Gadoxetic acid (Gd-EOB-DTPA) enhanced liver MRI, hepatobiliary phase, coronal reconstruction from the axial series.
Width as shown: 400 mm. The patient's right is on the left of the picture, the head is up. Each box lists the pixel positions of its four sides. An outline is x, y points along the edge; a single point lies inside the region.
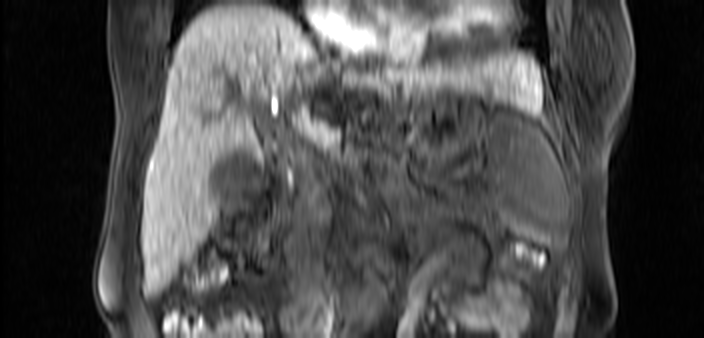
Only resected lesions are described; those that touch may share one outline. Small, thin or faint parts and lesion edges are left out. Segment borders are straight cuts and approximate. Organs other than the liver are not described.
Segment I is seen at outline (305, 106) (312, 121) (324, 121) (327, 127) (332, 127) (337, 133) (337, 141) (334, 147) (319, 147) (318, 143) (313, 142) (310, 136) (303, 136) (298, 128) (292, 125) (294, 112) (302, 111). Segment II: outline (493, 53) (528, 53) (539, 64) (540, 110) (525, 110) (506, 94) (476, 89) (385, 99) (366, 89) (352, 93) (338, 78) (330, 78) (331, 63) (359, 74) (440, 74) (466, 69). Segment IV: outline (300, 37) (309, 43) (313, 56) (317, 61) (319, 63) (328, 63) (331, 70) (327, 83) (316, 94) (311, 94) (308, 99) (300, 99) (296, 88) (300, 77) (298, 64) (302, 56). Segment V: outline (159, 126) (253, 127) (263, 159) (263, 188) (259, 199) (246, 210) (223, 210) (219, 220) (193, 249) (191, 257) (183, 260) (169, 283) (163, 284) (161, 289) (148, 289) (146, 294) (142, 228) (148, 194) (148, 165). Segment VIII: outline (218, 0) (267, 0) (275, 11) (281, 11) (293, 22) (299, 33) (301, 54) (295, 85) (299, 99) (285, 99) (282, 105) (251, 105) (247, 114) (253, 126) (161, 126) (168, 70) (172, 67) (178, 43). The hepatic lesion is seen at outline (225, 148) (252, 148) (257, 154) (257, 162) (263, 165) (261, 194) (246, 210) (223, 210) (210, 194) (208, 165) (214, 164) (216, 154), lying in segment V, measuring 39 mm on this slice, hypointense to the surrounding liver.